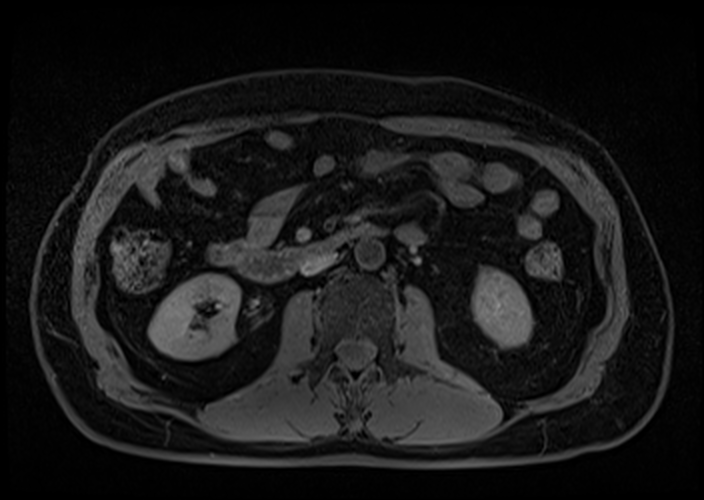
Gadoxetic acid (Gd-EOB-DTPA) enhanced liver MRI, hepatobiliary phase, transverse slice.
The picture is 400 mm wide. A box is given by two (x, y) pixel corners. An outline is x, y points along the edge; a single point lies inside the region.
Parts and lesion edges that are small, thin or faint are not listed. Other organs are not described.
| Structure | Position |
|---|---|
| right paraspinal muscle group | (202, 374)-(341, 439) |
| left paraspinal muscle group | (364, 378)-(499, 441) |